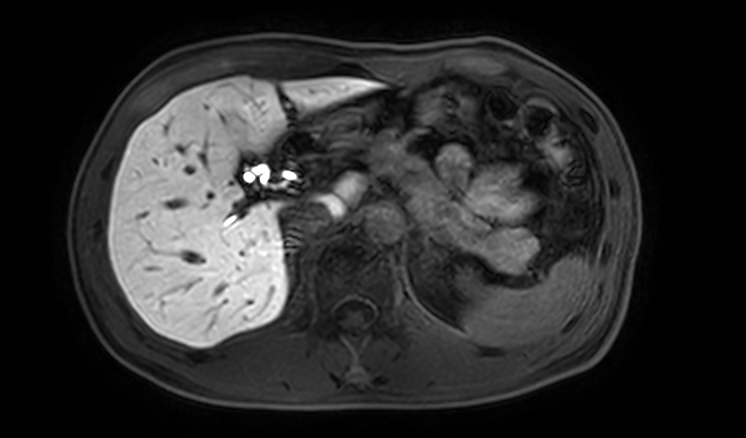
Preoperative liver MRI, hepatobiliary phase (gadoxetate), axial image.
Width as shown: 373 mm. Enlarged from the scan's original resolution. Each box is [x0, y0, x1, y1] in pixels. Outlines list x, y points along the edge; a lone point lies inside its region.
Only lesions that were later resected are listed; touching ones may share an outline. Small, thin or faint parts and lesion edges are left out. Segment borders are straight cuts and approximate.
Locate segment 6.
[112, 254, 285, 347].
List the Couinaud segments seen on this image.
Segments 1, 3, 4, 5 and 6.
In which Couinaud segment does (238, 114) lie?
Segment 4.